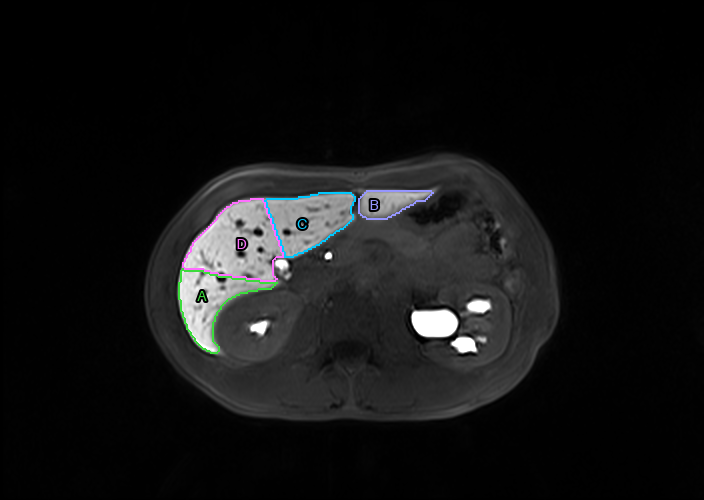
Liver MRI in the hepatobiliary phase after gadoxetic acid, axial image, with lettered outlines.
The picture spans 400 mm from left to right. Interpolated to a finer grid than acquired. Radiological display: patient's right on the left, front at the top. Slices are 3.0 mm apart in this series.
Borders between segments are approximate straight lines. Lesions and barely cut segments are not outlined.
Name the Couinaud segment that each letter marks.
A: Couinaud segment VI
B: Couinaud segment III
C: Couinaud segment IV
D: Couinaud segment V